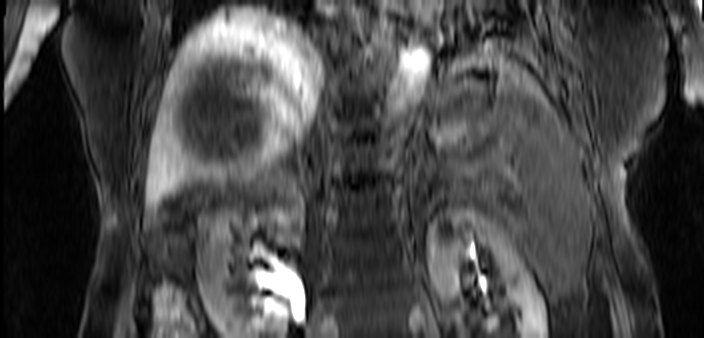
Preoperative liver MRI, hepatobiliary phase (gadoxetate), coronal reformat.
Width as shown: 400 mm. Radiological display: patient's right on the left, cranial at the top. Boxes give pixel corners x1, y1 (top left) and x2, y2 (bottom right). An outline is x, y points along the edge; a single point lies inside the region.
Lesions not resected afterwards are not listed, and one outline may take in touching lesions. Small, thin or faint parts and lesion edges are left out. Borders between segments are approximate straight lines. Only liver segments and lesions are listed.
Segment 6 lies at x1=144 y1=116 x2=313 y2=210. Segment 7: x1=160 y1=11 x2=319 y2=115. Hepatic lesion: x1=174 y1=58 x2=271 y2=173, lying in segments 6 and 7, 70 mm across on this slice, hypointense to the surrounding liver.